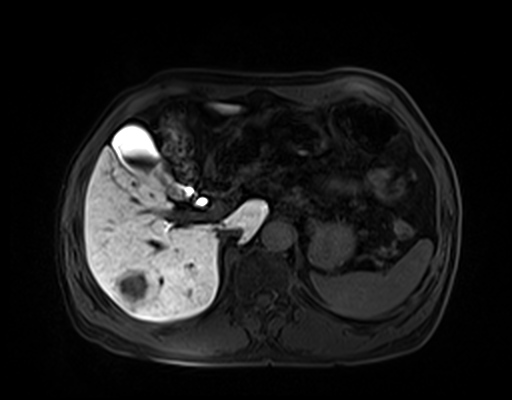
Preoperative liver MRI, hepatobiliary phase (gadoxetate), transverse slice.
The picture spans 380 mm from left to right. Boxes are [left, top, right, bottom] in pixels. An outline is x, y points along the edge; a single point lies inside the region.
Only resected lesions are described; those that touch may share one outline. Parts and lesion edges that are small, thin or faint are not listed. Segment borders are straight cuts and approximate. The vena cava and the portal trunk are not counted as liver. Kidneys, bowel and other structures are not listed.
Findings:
- Liver: [84, 148, 217, 321] and [224, 200, 267, 241]
- Spleen: outline 420,240 429,242 429,261 415,287 399,303 385,311 371,315 344,313 318,293 316,284 310,277 312,272 318,276 385,274 399,264
- Lesion: [114, 270, 151, 307]; lying in segment VI; longest diameter 29 mm here; hypointense relative to the liver